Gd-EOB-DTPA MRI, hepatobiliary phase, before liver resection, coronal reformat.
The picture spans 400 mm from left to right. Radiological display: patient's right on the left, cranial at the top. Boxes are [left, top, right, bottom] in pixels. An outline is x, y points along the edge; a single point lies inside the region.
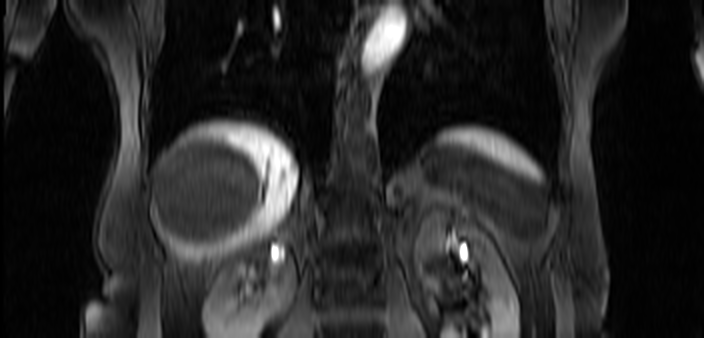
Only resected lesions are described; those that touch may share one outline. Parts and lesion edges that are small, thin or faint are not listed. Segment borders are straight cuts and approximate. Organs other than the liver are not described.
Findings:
- Segment 2: [440, 127, 509, 142]
- Segment 3: outline 439,142 517,143 521,151 543,172 538,179 525,179 522,173 505,168 496,157 488,157 486,152 475,152 472,147 439,147
- Segment 6: [152, 180, 295, 263]
- Segment 7: [150, 121, 297, 179]
- Hepatic lesion: [150, 132, 259, 247]; in segments 6 and 7; longest diameter 68 mm here; hypointense relative to the liver